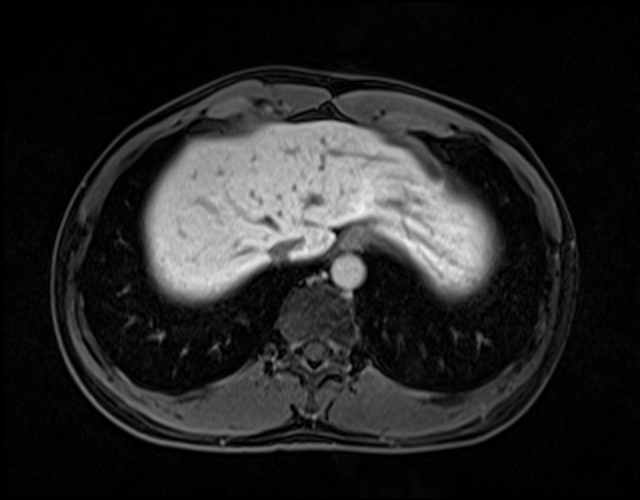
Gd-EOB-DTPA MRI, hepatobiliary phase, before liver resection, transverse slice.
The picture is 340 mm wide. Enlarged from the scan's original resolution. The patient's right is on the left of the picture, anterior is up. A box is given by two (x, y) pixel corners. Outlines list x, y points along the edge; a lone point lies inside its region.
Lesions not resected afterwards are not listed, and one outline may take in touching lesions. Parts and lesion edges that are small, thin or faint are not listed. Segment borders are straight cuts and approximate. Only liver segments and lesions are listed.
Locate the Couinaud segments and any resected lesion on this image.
Segment I occupies (286, 222)-(333, 257). Segment II lies at outline (324, 120) (365, 128) (382, 142) (405, 150) (432, 182) (485, 216) (493, 236) (493, 255) (489, 271) (477, 285) (471, 289) (440, 285) (414, 252) (386, 235) (373, 217) (352, 219) (337, 227) (306, 221) (304, 124). Segment IV is seen at outline (266, 124) (303, 124) (305, 128) (305, 221) (294, 223) (287, 233) (252, 201) (202, 141) (245, 136). Segment VII is seen at (150, 252)-(267, 299). Segment VIII: outline (194, 140) (203, 142) (251, 201) (285, 234) (285, 239) (267, 251) (150, 257) (146, 233) (148, 204) (164, 172).
No resected lesion lies on this slice.